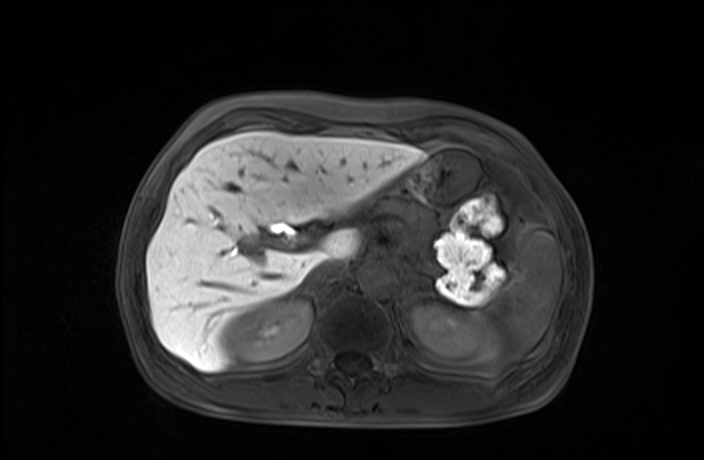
Gd-EOB-DTPA MRI, hepatobiliary phase, before liver resection, axial slice.
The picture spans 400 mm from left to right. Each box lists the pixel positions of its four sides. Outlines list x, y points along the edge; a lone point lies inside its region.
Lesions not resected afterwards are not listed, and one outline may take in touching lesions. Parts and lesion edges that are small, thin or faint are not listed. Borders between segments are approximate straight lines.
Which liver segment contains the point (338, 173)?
Segment 3.
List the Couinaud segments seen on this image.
Segments 1, 3, 4, 5 and 6.
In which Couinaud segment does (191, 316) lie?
Segment 6.
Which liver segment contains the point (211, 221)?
Segment 5.